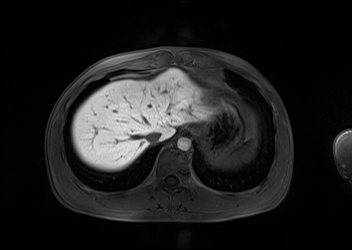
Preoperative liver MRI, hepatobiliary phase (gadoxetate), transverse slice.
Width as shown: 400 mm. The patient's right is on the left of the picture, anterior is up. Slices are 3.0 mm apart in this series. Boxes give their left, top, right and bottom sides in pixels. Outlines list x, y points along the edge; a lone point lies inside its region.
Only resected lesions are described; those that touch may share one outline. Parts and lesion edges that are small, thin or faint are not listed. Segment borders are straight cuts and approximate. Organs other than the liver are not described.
Segment I lies at (167, 132). Segment II is seen at (190, 103). Segment IV lies at (151, 100). Segment VII is seen at (113, 154). Segment VIII lies at (103, 114). The hepatic lesion is seen at left=200, top=88, right=224, bottom=106, located in segment II, measuring 29 mm on this slice, hypointense relative to the liver.